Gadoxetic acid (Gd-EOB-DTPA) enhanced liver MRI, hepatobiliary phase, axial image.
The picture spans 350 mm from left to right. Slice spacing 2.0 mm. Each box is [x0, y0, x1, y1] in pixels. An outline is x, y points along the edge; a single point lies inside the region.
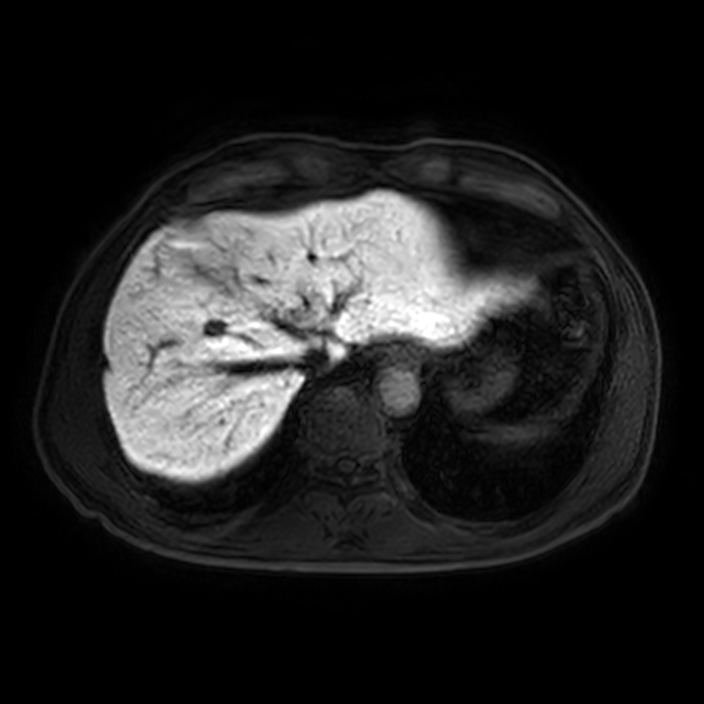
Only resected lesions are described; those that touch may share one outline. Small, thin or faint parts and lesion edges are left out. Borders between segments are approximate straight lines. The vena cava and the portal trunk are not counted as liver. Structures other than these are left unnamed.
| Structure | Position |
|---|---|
| liver | outline 378,190 427,208 464,276 507,276 525,295 457,343 384,333 348,343 341,359 312,341 334,335 323,319 300,321 307,299 301,311 266,313 303,342 277,364 303,379 271,433 195,481 136,465 108,407 104,349 134,258 151,246 201,276 198,228 212,214 293,214 |